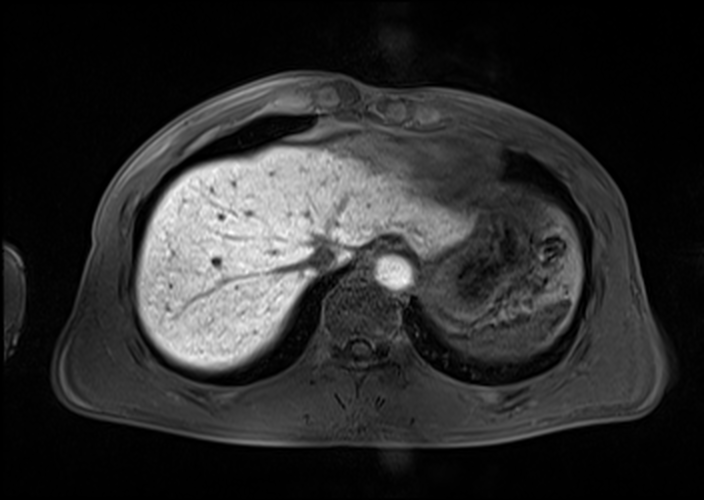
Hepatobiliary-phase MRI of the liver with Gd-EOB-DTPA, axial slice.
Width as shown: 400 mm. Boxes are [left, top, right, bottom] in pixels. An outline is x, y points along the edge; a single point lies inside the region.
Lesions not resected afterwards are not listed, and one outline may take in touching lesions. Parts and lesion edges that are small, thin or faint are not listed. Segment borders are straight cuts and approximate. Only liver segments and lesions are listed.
Anatomy and findings:
- Segment I (caudate lobe): outline 328,244 339,244 344,248 349,248 355,252 355,257 343,267 330,267 330,262 334,259 334,254 330,251
- Segment II (left lateral section, superior): outline 342,158 359,160 394,184 467,216 473,220 473,231 461,245 433,259 418,257 399,235 393,233 378,235 357,247 334,241 332,234 340,207
- Segment IV (left medial section): outline 266,146 319,146 341,156 339,207 331,239 316,239 208,161 237,158
- Segment VII (right posterior section, superior): outline 308,268 313,268 317,275 303,286 273,339 257,355 223,369 200,369 178,361 152,341 140,317 138,304 303,272
- Segment VIII (right anterior section, superior): outline 204,160 315,238 315,251 307,258 307,269 138,303 136,262 152,210 166,188 184,170